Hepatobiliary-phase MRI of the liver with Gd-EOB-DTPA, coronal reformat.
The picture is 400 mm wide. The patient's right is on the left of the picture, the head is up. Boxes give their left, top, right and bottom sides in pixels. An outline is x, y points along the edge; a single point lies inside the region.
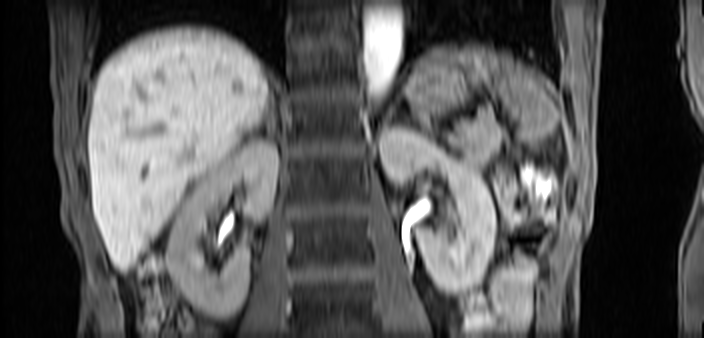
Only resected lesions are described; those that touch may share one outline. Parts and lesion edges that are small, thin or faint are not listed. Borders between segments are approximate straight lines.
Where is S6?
Outline (135, 142) (233, 143) (233, 146) (216, 163) (209, 163) (202, 173) (193, 175) (179, 196) (173, 215) (168, 216) (159, 228) (159, 236) (143, 244) (125, 274) (122, 268) (114, 267) (92, 209) (90, 154) (92, 143).
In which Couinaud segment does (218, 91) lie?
S7.
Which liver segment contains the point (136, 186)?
S6.
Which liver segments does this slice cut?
S6, S7 and S8.